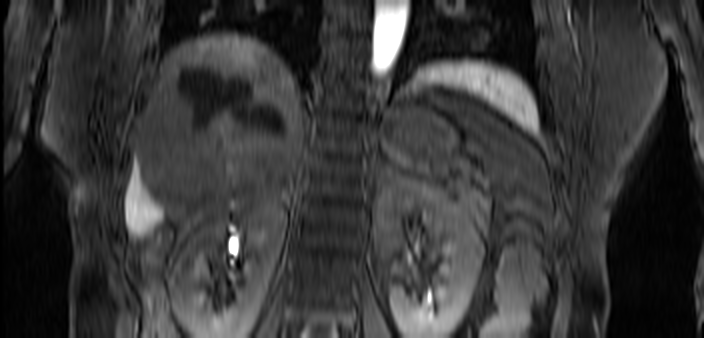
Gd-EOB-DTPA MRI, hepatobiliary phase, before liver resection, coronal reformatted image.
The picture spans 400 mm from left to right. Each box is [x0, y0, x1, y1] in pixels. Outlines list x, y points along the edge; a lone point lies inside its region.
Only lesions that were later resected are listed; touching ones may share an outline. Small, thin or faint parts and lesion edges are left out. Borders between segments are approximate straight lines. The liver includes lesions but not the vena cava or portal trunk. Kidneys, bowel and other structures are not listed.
The liver lies at box [124, 37, 307, 237] and outline 431,63 496,63 499,69 508,69 533,96 541,125 536,131 527,131 500,105 493,105 490,99 483,99 470,89 451,89 448,83 429,83 426,89 415,89 414,75 419,69 428,69. The spleen lies at outline 441,90 453,100 476,100 533,143 547,165 550,216 537,216 526,204 516,180 496,167 484,136 471,136 452,110 422,104. Focal liver lesion: [134, 37, 305, 226], located in S7, partly also S6, longest diameter 112 mm here, darker than the surrounding parenchyma.